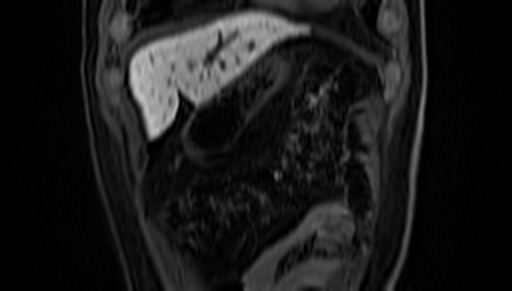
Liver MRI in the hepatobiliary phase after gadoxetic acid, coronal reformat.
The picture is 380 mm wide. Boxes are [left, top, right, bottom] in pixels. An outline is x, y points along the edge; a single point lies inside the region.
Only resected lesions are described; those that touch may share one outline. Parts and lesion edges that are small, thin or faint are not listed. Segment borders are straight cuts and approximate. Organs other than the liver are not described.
Segment 2 lies at outline 237,12 272,12 275,16 290,20 292,24 304,24 307,35 287,35 285,39 277,39 246,68 197,68 202,53 206,53 214,43 210,37 216,21 221,20 223,16 234,16. Segment 3: outline 195,68 243,69 243,71 238,76 234,76 228,84 215,92 208,100 195,104 184,92 188,77. Segment 4 is seen at outline 205,24 213,25 209,37 213,43 201,53 199,63 187,77 183,92 177,94 173,120 161,132 148,132 142,106 130,83 132,57 153,40 177,36 179,32 203,28.